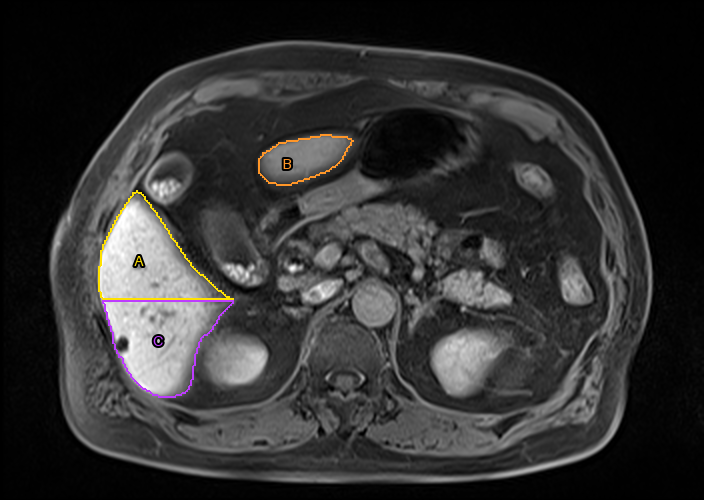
Gd-EOB-DTPA MRI, hepatobiliary phase, before liver resection, transverse slice, with regions outlined and lettered.
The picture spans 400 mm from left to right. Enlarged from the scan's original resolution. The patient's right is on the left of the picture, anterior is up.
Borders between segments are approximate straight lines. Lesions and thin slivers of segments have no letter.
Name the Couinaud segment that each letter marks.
A: segment 5
B: segment 3
C: segment 6